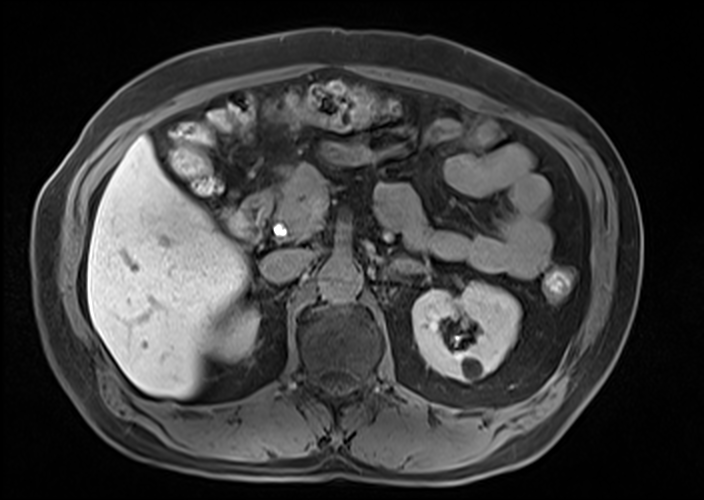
Preoperative liver MRI, hepatobiliary phase (gadoxetate), transverse slice.
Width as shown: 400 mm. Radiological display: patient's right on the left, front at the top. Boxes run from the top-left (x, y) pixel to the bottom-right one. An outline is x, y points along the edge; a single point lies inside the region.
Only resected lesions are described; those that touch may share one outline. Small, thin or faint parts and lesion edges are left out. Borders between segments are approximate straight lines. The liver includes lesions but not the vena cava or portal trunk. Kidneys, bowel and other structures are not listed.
Liver: outline 142,134 145,134 153,159 165,179 233,246 243,264 239,289 209,316 203,326 197,381 193,391 181,397 148,393 124,373 96,329 88,303 88,256 96,214 114,172. The right paraspinal muscle group (erector spinae) is seen at outline 280,402 291,402 302,414 310,406 321,406 327,412 329,429 317,440 311,457 204,453 186,445 176,433 180,424 237,422 246,412. The left paraspinal muscle group (erector spinae) lies at outline 402,408 425,410 432,426 438,425 438,414 479,416 485,420 489,437 469,457 435,469 384,467 358,459 352,453 354,436 344,427 344,412 365,410 375,422 384,410.